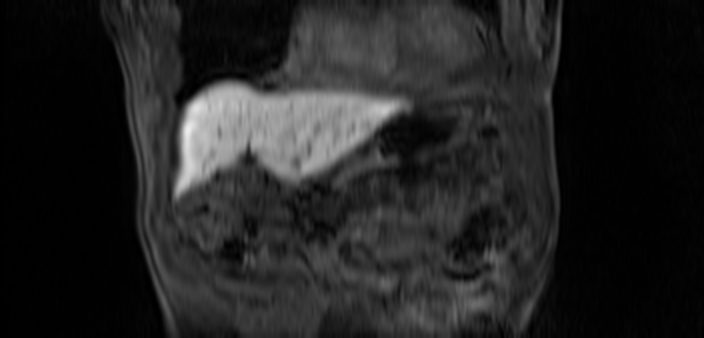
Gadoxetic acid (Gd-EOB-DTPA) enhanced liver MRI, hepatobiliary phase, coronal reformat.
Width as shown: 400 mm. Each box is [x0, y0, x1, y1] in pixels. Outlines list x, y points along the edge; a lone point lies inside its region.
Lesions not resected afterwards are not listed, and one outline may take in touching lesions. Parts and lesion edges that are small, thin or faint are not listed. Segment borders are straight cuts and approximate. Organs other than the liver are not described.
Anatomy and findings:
- Segment II (left lateral section, superior): [288, 90, 403, 126]
- Segment III (left lateral section, inferior): [252, 126, 373, 179]
- Segment IV (left medial section): outline 208,85 245,85 255,95 284,95 287,90 308,90 309,94 276,136 252,142 251,147 246,142 242,152 221,163 206,179 177,184 178,128 188,101
No resected lesion lies on this slice.